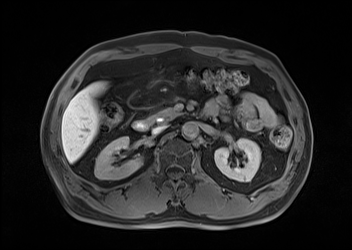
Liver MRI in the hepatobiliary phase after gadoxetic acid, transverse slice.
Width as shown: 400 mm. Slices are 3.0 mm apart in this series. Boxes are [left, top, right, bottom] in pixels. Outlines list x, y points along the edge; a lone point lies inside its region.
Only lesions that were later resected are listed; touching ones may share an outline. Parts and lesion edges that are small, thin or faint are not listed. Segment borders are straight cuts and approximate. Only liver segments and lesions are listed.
Located structures:
- Segment V: outline 98,81 104,81 104,87 95,95 93,100 97,113 97,125 94,133 87,131 62,132 62,118 70,101 85,87
- Segment VI: outline 68,132 87,132 93,134 92,139 86,149 73,163 69,162 62,145 62,133